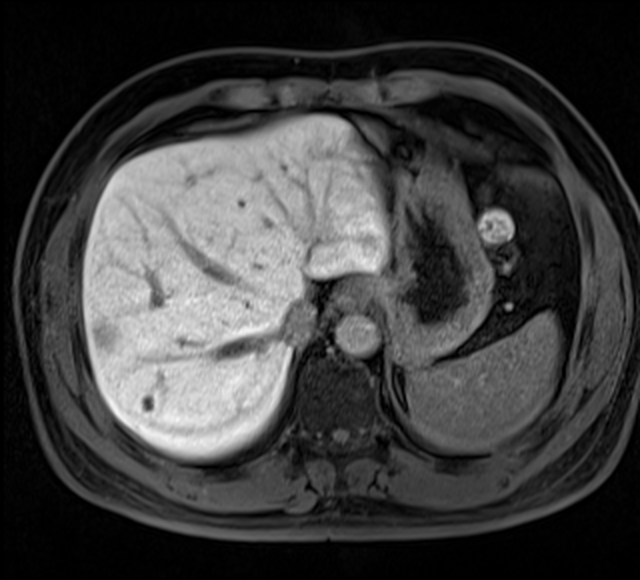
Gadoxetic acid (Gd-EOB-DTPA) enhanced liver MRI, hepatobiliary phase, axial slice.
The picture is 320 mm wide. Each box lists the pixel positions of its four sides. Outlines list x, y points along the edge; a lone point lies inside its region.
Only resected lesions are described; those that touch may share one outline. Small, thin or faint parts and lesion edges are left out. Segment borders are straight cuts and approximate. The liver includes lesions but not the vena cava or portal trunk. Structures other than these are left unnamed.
{"liver": "outline (312, 114) (343, 120) (365, 154) (387, 234) (385, 259) (373, 271) (329, 277) (303, 274) (305, 291) (289, 302) (273, 334) (291, 352) (283, 389) (267, 421) (249, 439) (209, 455) (160, 447) (112, 411) (96, 381) (82, 292) (84, 256) (98, 202) (114, 172) (146, 152) (204, 138) (245, 136)", "spleen": "outline (544, 314) (551, 316) (555, 324) (559, 347) (547, 391) (537, 407) (493, 439) (479, 441) (436, 439) (418, 423) (410, 400) (406, 399) (406, 378) (416, 372) (461, 364) (472, 354) (493, 348) (496, 342) (513, 340) (526, 324)", "hepatic lesion": "outline (94, 314) (105, 314) (114, 326) (119, 326) (123, 334) (121, 345) (111, 355) (103, 357) (96, 355) (96, 346) (92, 343) (92, 328) (90, 327) (90, 318); located in Couinaud segment VIII; longest diameter 22 mm here; hypointense to the surrounding liver"}